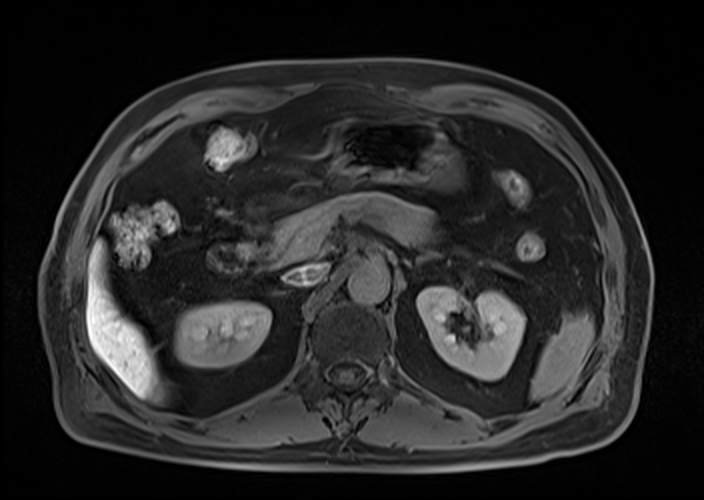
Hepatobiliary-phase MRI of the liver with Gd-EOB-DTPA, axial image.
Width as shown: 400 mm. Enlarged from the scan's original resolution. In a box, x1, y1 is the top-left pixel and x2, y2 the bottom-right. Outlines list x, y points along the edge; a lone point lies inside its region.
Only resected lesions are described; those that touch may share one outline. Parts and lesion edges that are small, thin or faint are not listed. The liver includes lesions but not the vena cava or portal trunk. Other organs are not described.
The liver is seen at outline 98,240 103,240 103,281 119,311 137,326 157,360 155,369 161,382 161,395 155,401 144,401 132,395 112,368 98,359 88,343 84,321 88,258. Spleen: outline 574,318 583,318 589,324 589,337 585,338 581,357 559,387 538,395 534,389 538,360 542,359 546,346 558,337 562,326 573,322. Right paraspinal muscle group: x1=212 y1=396 x2=339 y2=445. The left paraspinal muscle group occupies x1=352 y1=394 x2=479 y2=447.